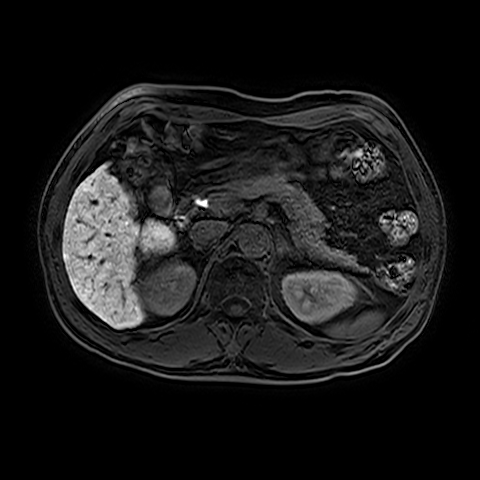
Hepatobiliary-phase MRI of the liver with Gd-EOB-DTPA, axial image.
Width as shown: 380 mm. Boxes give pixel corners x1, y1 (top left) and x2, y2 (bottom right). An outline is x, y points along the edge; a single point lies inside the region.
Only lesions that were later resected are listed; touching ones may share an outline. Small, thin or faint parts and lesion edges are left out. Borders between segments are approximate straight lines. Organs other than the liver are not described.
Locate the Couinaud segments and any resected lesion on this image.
S5: (99, 221). S6 is seen at (103, 283).